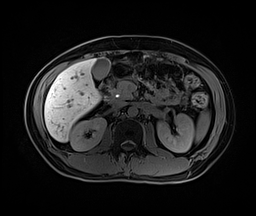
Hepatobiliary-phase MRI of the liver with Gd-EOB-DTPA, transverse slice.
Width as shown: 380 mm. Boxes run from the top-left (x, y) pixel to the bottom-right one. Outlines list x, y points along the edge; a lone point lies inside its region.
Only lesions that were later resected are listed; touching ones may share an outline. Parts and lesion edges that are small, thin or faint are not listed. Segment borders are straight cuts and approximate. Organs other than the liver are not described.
{"Couinaud segment V": "outline 91,59 94,60 94,62 90,68 91,78 94,87 99,95 99,99 94,105 46,100 50,88 59,74 76,63", "Couinaud segment VI": "outline 46,101 91,105 93,106 73,122 68,132 67,140 60,141 53,137 47,128 44,114"}
No resected lesion lies on this slice.